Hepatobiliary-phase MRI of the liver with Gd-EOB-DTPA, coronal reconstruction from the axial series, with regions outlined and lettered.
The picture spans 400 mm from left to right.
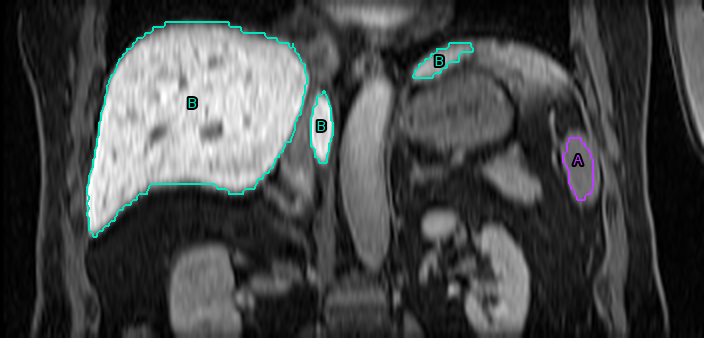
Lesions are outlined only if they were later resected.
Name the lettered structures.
A: spleen
B: liver